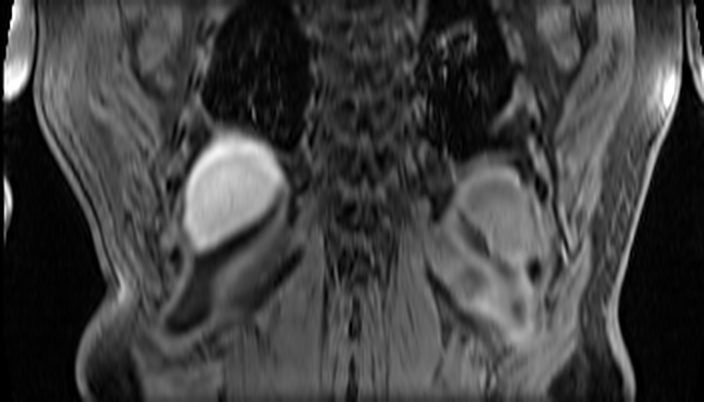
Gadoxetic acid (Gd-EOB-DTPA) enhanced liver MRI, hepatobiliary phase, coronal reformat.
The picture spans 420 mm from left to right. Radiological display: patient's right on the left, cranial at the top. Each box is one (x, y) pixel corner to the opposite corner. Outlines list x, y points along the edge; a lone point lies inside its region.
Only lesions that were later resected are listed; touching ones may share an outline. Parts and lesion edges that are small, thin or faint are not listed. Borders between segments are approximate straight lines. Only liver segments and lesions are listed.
{"segment VI (right posterior section, inferior)": "outline 197,165 272,165 281,172 283,179 273,199 246,225 239,225 210,245 197,245 186,229 186,192", "segment VII (right posterior section, superior)": "outline 217,146 250,146 253,151 258,151 261,156 266,156 267,159 271,162 271,164 270,165 199,165 198,162 200,157 204,156 207,151 214,151"}
No resected lesion lies on this slice.